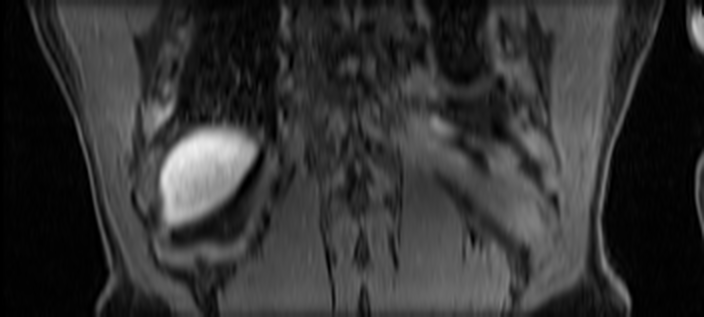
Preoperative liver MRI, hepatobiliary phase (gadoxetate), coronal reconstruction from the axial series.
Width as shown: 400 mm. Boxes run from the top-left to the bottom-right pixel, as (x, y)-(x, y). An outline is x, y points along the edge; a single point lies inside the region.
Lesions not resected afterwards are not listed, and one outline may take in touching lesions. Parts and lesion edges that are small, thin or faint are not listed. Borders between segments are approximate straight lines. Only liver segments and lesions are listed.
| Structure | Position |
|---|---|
| segment 6 | outline (187, 142) (242, 142) (251, 149) (251, 157) (235, 188) (218, 205) (205, 210) (202, 216) (194, 216) (192, 221) (169, 221) (164, 209) (162, 170) (174, 149) |
| segment 7 | outline (197, 132) (226, 132) (229, 137) (240, 137) (241, 141) (240, 142) (189, 142) (188, 138) (189, 137) (194, 137) |
This slice passes through no resected lesion.